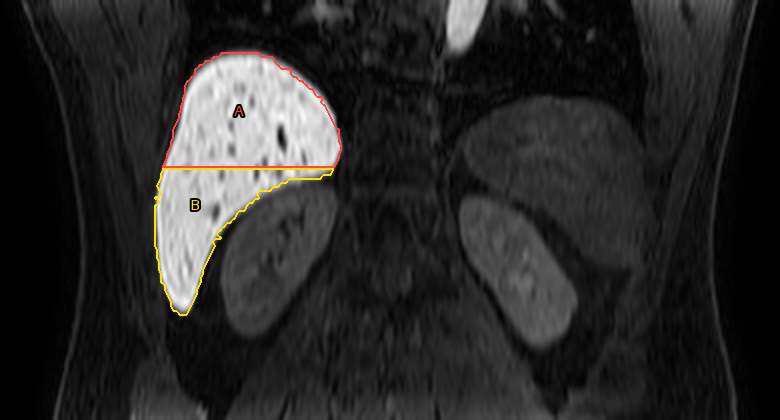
Hepatobiliary-phase MRI of the liver with Gd-EOB-DTPA, coronal reformatted image, with lettered outlines.
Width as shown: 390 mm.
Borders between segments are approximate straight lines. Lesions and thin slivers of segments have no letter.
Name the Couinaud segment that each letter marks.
A: segment 7
B: segment 6